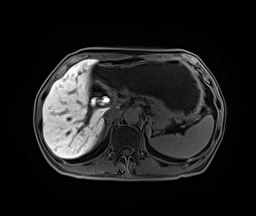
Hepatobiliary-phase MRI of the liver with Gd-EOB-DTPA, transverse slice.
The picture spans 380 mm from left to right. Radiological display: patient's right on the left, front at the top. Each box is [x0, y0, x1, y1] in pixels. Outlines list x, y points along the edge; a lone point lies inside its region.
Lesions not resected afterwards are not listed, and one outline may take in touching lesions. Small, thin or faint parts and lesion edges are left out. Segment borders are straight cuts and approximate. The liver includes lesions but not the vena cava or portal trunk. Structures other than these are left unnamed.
{"liver": "outline 82,59 94,59 92,66 85,74 85,102 93,110 96,110 98,108 107,108 107,109 102,113 104,125 94,143 87,152 78,156 63,157 54,153 44,138 42,126 43,102 51,86 55,82 61,79 72,65", "spleen": "outline 208,115 210,115 213,119 212,130 207,143 193,155 188,157 174,157 156,150 151,145 150,141 153,138 160,137 161,135 172,135 175,138 183,137 192,127"}
No resected lesion lies on this slice.